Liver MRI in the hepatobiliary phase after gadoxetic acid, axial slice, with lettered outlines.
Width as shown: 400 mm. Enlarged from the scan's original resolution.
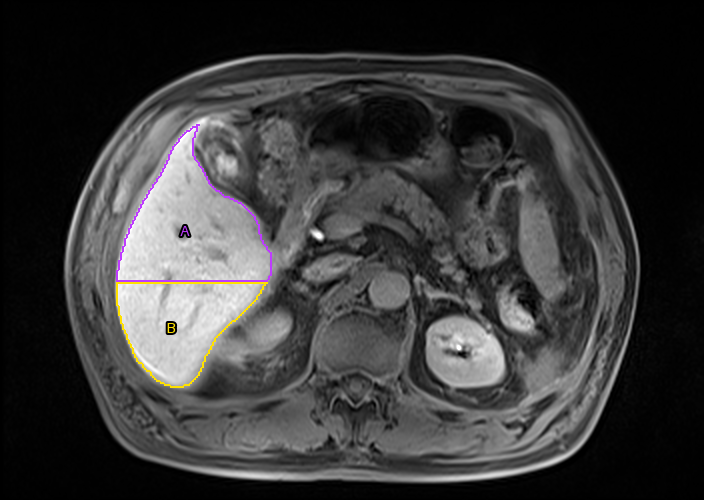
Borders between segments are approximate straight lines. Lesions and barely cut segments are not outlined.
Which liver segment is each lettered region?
A: segment V
B: segment VI